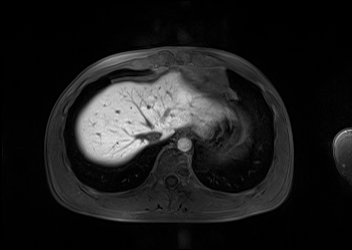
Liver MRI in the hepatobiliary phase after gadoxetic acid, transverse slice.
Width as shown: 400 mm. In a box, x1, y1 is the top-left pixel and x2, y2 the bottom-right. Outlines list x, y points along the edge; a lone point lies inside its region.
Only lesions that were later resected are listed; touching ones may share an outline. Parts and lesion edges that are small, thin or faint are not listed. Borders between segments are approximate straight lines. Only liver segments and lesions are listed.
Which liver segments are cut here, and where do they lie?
Segment 1: outline 163,127 166,127 167,129 169,129 170,130 174,131 174,133 168,138 167,138 164,140 161,140 160,139 160,137 162,135 162,134 159,131 159,130 160,129 160,128 162,128. Segment 2 is seen at outline 176,74 178,74 188,86 197,92 216,99 223,105 225,110 224,119 210,129 207,135 199,134 191,125 184,125 174,130 164,126 168,104 171,100 175,86. Segment 4 is seen at outline 168,73 173,73 175,75 174,86 170,100 167,104 163,126 160,127 158,131 155,131 137,108 137,106 116,83 127,81 151,84. Segment 7: x1=76 y1=137 x2=146 y2=166. Segment 8 lies at outline 112,83 115,83 136,106 136,108 153,129 153,131 141,133 133,137 76,140 76,120 81,109 84,107 92,96.
No resected lesion lies on this slice.